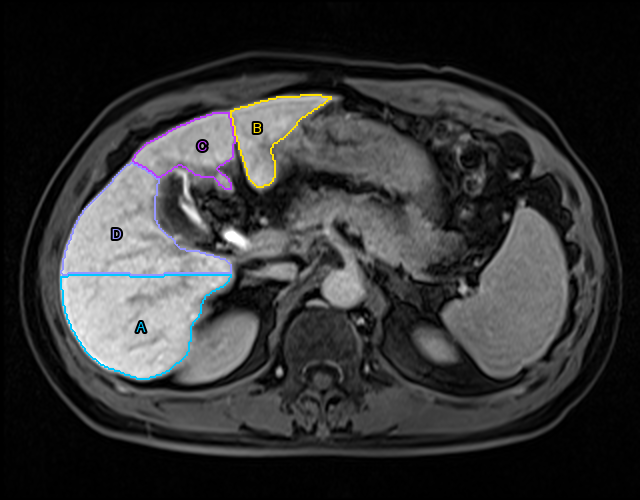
Gd-EOB-DTPA MRI, hepatobiliary phase, before liver resection, axial image, with lettered outlines.
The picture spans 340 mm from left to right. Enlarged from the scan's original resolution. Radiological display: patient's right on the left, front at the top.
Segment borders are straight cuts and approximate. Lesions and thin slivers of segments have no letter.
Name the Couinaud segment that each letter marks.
A: segment 6
B: segment 3
C: segment 4
D: segment 5